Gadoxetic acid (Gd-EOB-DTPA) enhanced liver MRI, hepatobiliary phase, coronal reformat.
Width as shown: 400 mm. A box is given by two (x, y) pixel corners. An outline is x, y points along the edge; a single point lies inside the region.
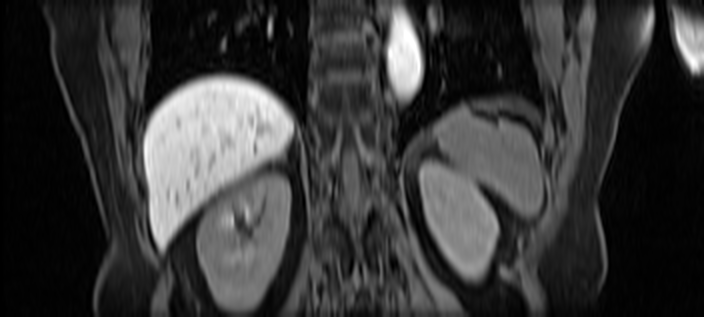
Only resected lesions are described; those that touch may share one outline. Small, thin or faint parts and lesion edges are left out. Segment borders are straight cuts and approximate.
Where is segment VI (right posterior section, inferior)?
Outline (149, 126) (291, 127) (291, 135) (277, 157) (269, 157) (266, 163) (259, 163) (248, 173) (241, 173) (238, 179) (209, 194) (190, 216) (185, 217) (165, 246) (159, 247) (150, 220) (150, 191) (144, 162) (144, 138).
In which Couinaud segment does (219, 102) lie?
Segment VII (right posterior section, superior).
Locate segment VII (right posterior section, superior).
Outline (215, 74) (228, 74) (231, 79) (248, 79) (251, 85) (261, 85) (269, 95) (275, 96) (291, 117) (291, 126) (150, 125) (154, 112) (169, 95) (174, 95) (182, 85) (194, 85) (197, 79) (212, 79).
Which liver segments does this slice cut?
Segments VI and VII.
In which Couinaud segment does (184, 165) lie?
Segment VI (right posterior section, inferior).